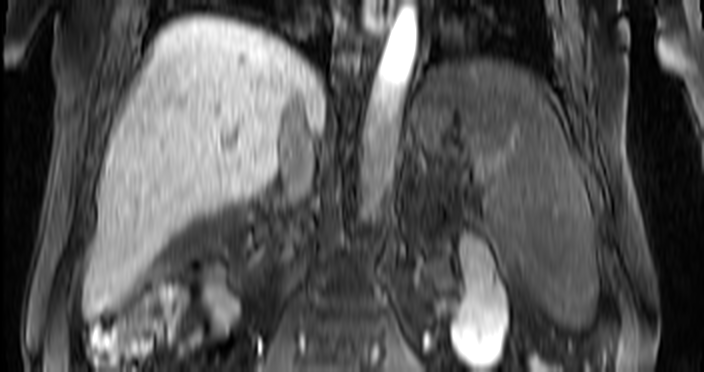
Hepatobiliary-phase MRI of the liver with Gd-EOB-DTPA, coronal reformatted image.
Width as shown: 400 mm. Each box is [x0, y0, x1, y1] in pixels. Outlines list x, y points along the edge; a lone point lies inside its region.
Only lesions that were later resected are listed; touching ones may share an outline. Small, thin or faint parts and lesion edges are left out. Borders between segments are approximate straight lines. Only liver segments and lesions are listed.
Segment I: [300, 71, 325, 133]. Segment V is seen at outline 271,139 277,139 277,168 267,168 266,164 272,163 274,158 272,156 261,156 260,152 254,149 255,145 268,145. Segment VI occupies outline 123,110 278,110 277,138 253,146 273,158 265,167 277,172 268,191 255,191 246,202 219,202 191,220 114,307 85,319 82,274 94,254 102,170. Segment VII: [126, 12, 311, 110]. Segment VIII is seen at outline 165,29 199,30 202,40 169,42 171,47 191,47 190,51 175,53 177,58 190,58 190,63 146,63 147,58 154,56 158,36.
No resected lesion lies on this slice.